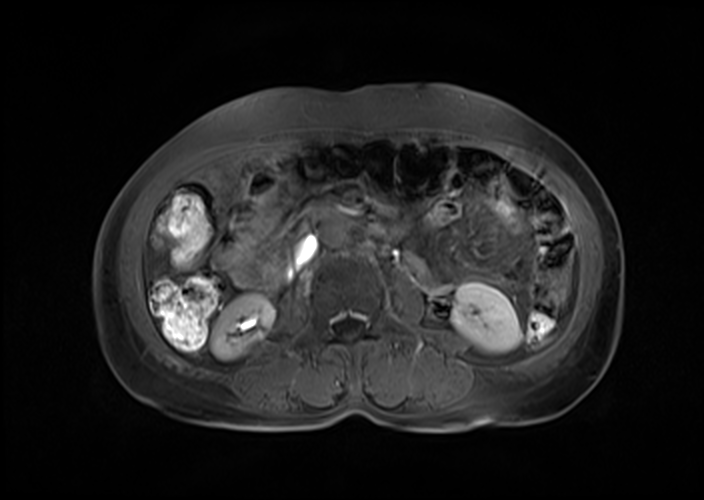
Liver MRI in the hepatobiliary phase after gadoxetic acid, axial image.
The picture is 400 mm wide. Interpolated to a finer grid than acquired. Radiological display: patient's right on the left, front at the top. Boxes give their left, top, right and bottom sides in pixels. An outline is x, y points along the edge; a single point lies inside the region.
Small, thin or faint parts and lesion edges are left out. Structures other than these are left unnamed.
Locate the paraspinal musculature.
The right paraspinal musculature is seen at (318, 380). The left paraspinal musculature is seen at outline (408, 342) (427, 344) (428, 348) (448, 358) (457, 358) (471, 370) (471, 385) (459, 395) (435, 405) (410, 407) (407, 399) (397, 403) (380, 401) (366, 383) (368, 362) (372, 354) (382, 348) (393, 350) (397, 356).